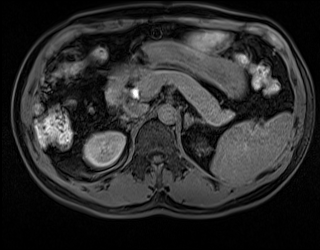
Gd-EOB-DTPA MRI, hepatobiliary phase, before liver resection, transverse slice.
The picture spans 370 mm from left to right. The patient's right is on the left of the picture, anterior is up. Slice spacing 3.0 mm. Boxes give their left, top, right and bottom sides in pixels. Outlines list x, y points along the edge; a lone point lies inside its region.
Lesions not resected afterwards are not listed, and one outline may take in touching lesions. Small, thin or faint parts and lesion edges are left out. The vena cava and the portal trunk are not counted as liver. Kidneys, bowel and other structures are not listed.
The liver lies at (201, 41). Spleen: outline (282, 114) (291, 117) (291, 130) (283, 147) (264, 168) (251, 177) (240, 181) (227, 181) (213, 171) (213, 159) (222, 136) (242, 122) (249, 122) (249, 129) (254, 131) (267, 125) (275, 117). Right paraspinal muscle group (erector spinae): outline (150, 172) (153, 173) (155, 182) (153, 187) (147, 187) (153, 193) (148, 194) (148, 198) (141, 202) (111, 201) (89, 196) (91, 189) (101, 191) (109, 181) (119, 175) (129, 174) (136, 181) (143, 182). The left paraspinal muscle group (erector spinae) lies at outline (166, 170) (172, 174) (174, 182) (178, 178) (183, 180) (193, 171) (201, 177) (213, 191) (219, 191) (227, 188) (232, 189) (226, 197) (211, 202) (190, 202) (183, 199) (177, 200) (168, 194) (170, 188) (162, 183) (163, 173).
No lesion that was later resected is cut by this slice.